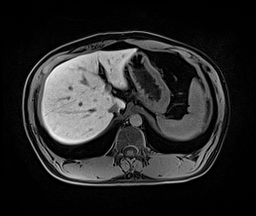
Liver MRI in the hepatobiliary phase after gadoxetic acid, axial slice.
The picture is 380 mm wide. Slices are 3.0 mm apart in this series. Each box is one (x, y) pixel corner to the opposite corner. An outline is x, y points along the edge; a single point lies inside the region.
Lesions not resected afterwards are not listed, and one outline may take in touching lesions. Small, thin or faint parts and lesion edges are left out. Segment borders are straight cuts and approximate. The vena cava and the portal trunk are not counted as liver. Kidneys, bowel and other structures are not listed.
Liver: outline 133,48 135,51 122,68 125,81 123,87 115,86 109,80 105,68 98,62 97,74 104,83 104,89 112,97 120,99 124,107 119,108 113,104 108,109 112,114 108,124 87,140 67,143 54,138 46,128 42,116 44,87 50,73 62,63 81,55. The spleen occupies outline 194,78 197,79 197,82 200,85 204,99 205,114 203,118 203,125 201,130 188,138 170,137 160,129 157,122 157,118 158,117 166,120 178,120 188,113 187,107 189,86.
No lesion that was later resected is cut by this slice.